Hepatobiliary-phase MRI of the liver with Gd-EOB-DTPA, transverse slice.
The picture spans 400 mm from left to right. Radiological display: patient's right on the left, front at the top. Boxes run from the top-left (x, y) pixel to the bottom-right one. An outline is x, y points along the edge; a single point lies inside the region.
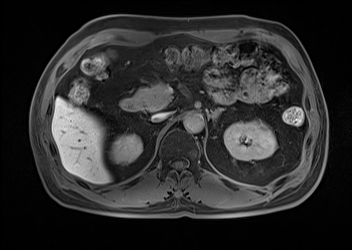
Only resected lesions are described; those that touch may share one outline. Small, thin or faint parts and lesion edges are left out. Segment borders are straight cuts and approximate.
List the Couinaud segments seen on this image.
Segments 5 and 6.
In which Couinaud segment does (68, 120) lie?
Segment 5.
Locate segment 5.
Outline 57,96 62,97 69,104 72,104 73,106 94,118 94,120 101,125 101,133 52,135 52,120 55,110 54,101.